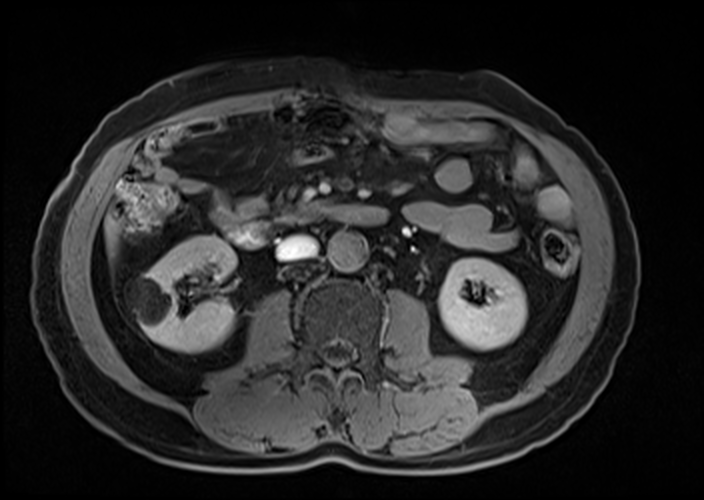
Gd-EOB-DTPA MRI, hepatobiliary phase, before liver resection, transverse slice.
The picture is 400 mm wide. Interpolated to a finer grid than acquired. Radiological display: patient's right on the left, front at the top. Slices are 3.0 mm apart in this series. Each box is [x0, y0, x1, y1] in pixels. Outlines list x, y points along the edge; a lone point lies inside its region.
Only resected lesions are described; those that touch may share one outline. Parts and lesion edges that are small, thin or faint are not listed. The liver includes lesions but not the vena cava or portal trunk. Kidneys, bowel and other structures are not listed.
The liver lies at (111, 227). The right paraspinal muscle group (erector spinae) lies at outline 250,382 273,382 278,388 290,390 296,384 317,386 325,400 321,408 323,423 313,432 311,443 271,451 234,451 200,423 196,415 200,400 231,394. The left paraspinal muscle group (erector spinae) occupies outline 352,386 361,386 376,394 465,394 473,400 477,419 471,433 435,453 396,455 390,449 398,439 395,433 381,447 364,447 352,433 352,414 344,405 344,394.